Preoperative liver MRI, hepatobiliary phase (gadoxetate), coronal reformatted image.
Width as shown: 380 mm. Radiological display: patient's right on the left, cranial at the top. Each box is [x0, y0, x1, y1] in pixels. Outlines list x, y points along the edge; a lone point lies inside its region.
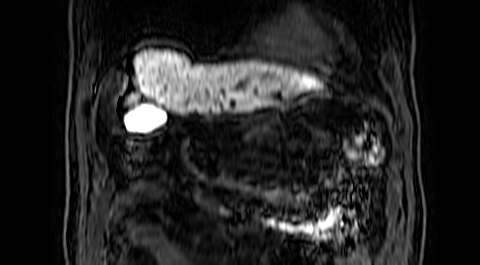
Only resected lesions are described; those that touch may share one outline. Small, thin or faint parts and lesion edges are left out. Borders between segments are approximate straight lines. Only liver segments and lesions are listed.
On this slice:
- Segment 2: [198, 61, 321, 90]
- Segment 3: [195, 91, 301, 113]
- Segment 4: [135, 50, 202, 113]
No lesion that was later resected is cut by this slice.